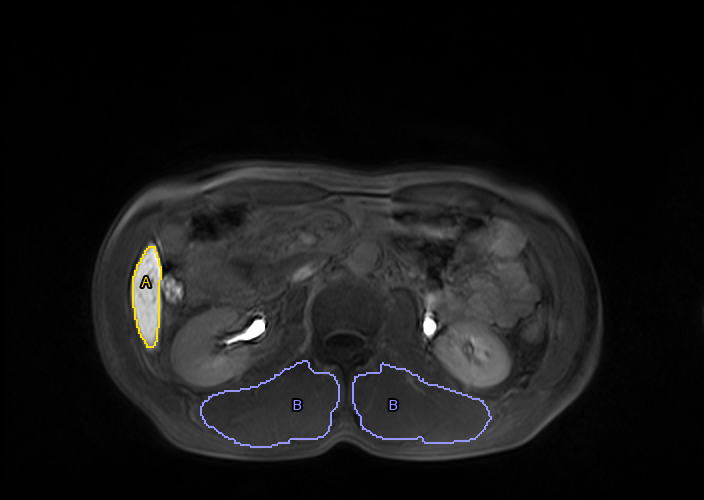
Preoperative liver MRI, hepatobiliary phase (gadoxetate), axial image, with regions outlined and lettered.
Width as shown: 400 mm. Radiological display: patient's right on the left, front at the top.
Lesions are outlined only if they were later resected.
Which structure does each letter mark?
A: liver
B: back muscle group (paraspinal)